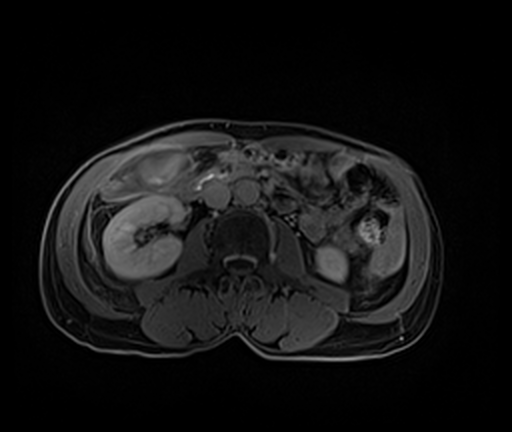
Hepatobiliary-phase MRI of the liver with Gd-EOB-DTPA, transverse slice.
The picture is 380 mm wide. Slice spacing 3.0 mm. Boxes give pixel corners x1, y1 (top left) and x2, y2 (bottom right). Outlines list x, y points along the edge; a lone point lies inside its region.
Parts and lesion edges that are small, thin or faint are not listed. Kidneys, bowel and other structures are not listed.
The right paraspinal musculature occupies x1=140 y1=288 x2=231 y2=345. The left paraspinal musculature lies at x1=248 y1=292 x2=337 y2=351.